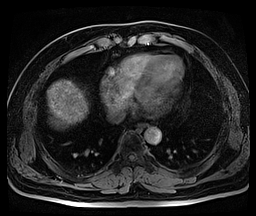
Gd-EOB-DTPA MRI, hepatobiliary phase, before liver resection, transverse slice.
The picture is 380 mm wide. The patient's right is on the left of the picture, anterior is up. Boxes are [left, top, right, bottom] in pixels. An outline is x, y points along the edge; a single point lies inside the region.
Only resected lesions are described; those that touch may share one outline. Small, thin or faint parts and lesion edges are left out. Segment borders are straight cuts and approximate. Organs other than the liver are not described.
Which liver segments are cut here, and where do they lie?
Segment IV lies at outline 59,81 68,81 73,84 82,93 86,103 51,87. Segment VIII lies at outline 50,88 57,90 85,103 87,105 86,114 80,120 74,123 60,127 54,126 51,122 51,112 48,102 48,90.